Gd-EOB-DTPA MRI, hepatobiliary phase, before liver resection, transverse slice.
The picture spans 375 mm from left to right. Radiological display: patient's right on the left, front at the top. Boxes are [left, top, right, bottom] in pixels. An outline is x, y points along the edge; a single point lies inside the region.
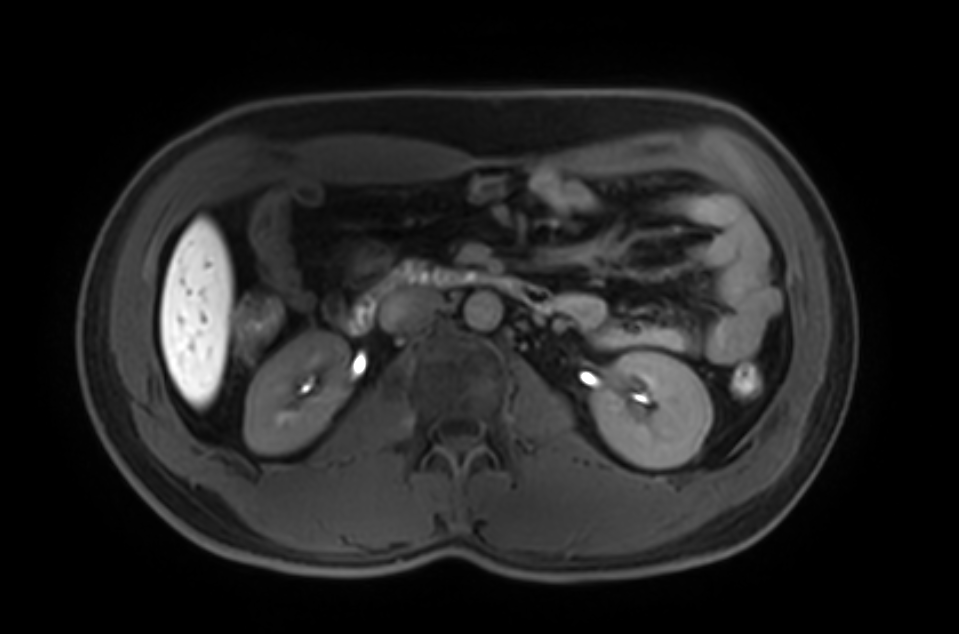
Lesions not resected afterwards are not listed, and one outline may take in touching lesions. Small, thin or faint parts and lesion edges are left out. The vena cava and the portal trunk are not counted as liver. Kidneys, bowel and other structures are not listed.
On this slice:
- Liver: outline 201,219 211,223 225,248 230,307 218,385 207,401 192,403 173,380 164,355 162,303 180,239
- Right back muscle group (paraspinal): outline 386,456 410,459 418,475 428,475 432,468 447,470 449,515 436,513 431,533 415,545 299,547 263,535 249,517 247,493 263,475 313,466 358,466
- Left back muscle group (paraspinal): outline 544,456 575,461 596,472 650,479 675,495 673,515 655,533 618,547 530,551 491,545 482,531 484,518 471,522 466,513 468,484 483,470 506,475 515,486 525,463
No resected lesion lies on this slice.